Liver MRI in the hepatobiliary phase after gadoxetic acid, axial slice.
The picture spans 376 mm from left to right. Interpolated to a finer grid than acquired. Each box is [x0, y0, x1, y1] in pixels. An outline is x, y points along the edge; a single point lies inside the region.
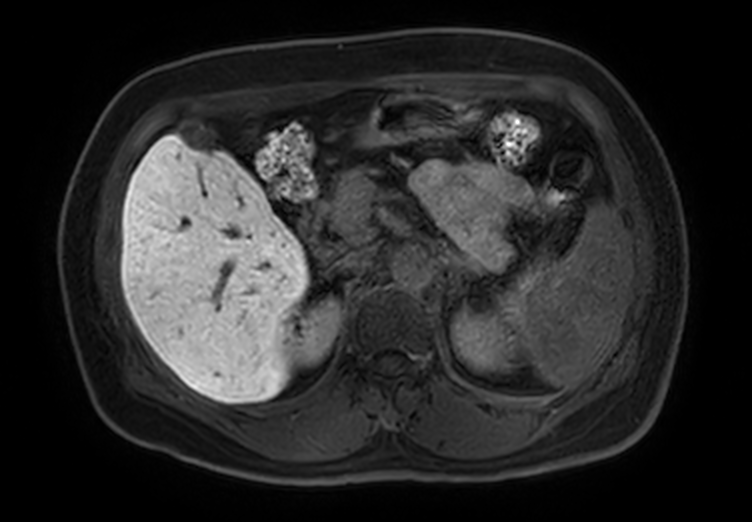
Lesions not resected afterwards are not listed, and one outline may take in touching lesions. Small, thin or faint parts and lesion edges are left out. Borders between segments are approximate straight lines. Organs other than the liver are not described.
S5 occupies outline 186,120 207,124 221,138 227,155 261,188 273,215 299,244 305,275 122,273 124,202 132,176 148,150. S6 lies at outline 122,274 305,276 301,295 283,318 283,385 271,397 257,401 220,401 190,387 142,333 126,301. The liver lesion occupies outline 186,120 197,120 206,128 209,128 214,134 217,134 221,138 221,149 219,151 194,151 190,149 178,135 178,126, located in S5, measuring 24 mm on this slice, darker than the surrounding parenchyma.